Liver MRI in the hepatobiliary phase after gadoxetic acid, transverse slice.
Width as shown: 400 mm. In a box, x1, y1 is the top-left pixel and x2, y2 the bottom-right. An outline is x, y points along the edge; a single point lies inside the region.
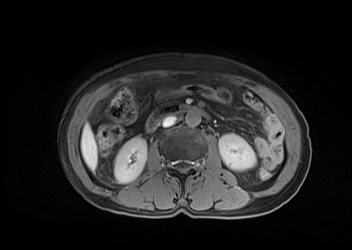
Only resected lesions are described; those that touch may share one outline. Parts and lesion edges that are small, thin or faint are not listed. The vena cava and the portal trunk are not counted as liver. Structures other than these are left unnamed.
The liver lies at outline 86,125 89,127 91,131 96,149 96,164 93,169 86,162 82,151 82,136 83,130. Right back muscle group (paraspinal): outline 156,178 169,179 176,182 177,191 172,198 171,206 165,208 156,208 154,206 152,208 138,207 123,203 119,199 118,195 120,192 138,188 146,182. The left back muscle group (paraspinal) occupies outline 207,177 221,182 228,188 243,190 248,195 248,200 242,207 231,210 215,209 215,201 206,209 194,208 186,189 187,183 190,180.
This slice passes through no resected lesion.